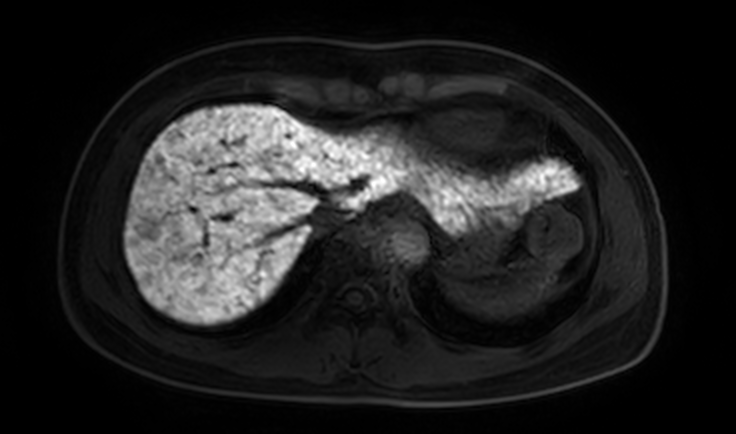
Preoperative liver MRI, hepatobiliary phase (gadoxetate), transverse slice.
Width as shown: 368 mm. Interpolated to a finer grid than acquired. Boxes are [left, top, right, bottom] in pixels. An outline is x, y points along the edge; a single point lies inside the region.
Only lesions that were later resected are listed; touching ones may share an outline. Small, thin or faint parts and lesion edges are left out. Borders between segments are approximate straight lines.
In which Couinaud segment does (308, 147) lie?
Couinaud segment IV.
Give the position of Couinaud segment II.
Outline 334,130 373,134 380,146 407,152 426,170 470,182 563,162 577,172 579,189 519,213 494,213 450,229 401,187 379,199 336,195.
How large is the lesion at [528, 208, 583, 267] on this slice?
About 30 mm.
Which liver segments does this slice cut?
Couinaud segments II, IV, VII and VIII.